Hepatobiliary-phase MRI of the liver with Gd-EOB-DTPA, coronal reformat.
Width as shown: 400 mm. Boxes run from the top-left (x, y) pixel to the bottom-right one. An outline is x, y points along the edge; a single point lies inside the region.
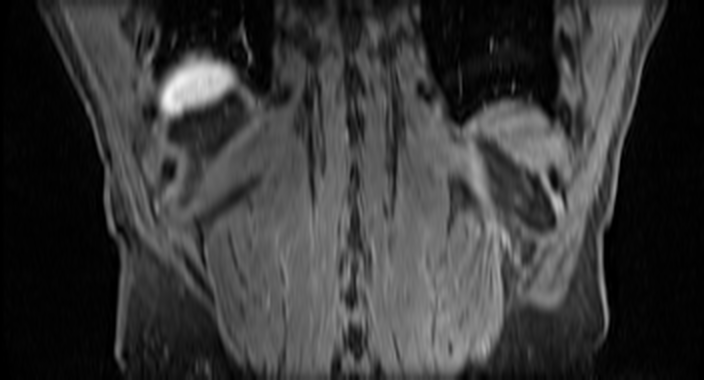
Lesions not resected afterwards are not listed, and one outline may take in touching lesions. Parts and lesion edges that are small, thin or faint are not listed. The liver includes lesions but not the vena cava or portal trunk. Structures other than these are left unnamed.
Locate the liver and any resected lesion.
The liver is seen at (158, 54) to (231, 120).
No lesion that was later resected is cut by this slice.